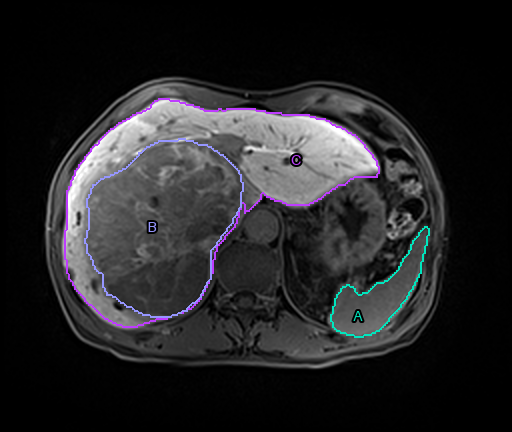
Liver MRI in the hepatobiliary phase after gadoxetic acid, transverse slice, with lettered outlines.
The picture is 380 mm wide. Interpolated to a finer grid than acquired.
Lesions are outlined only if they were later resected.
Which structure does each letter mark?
A: spleen
B: lesion (later resected)
C: liver